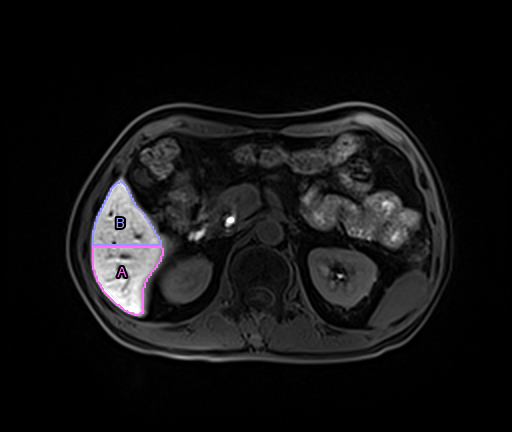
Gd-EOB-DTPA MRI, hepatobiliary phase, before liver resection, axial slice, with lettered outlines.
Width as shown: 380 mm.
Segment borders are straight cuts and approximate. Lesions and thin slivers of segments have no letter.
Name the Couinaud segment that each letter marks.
A: Couinaud segment VI
B: Couinaud segment V